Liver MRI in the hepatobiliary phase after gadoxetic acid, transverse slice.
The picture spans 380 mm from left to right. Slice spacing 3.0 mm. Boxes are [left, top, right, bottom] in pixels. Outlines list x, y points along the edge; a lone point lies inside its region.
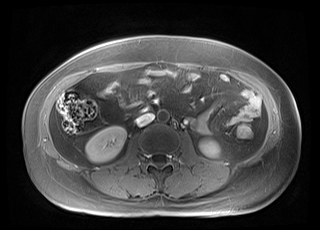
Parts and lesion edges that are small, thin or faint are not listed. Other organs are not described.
Right back muscle group (paraspinal): outline 125,165 128,166 127,173 138,167 142,175 153,179 155,182 154,191 145,197 135,196 131,193 127,197 120,197 103,191 91,178 92,172 101,169 116,171. The left back muscle group (paraspinal) lies at outline 200,163 203,163 205,166 211,163 220,163 226,166 228,168 227,178 214,189 198,195 183,195 175,198 165,191 166,181 171,175 180,172 182,167 186,167 193,171 194,167.